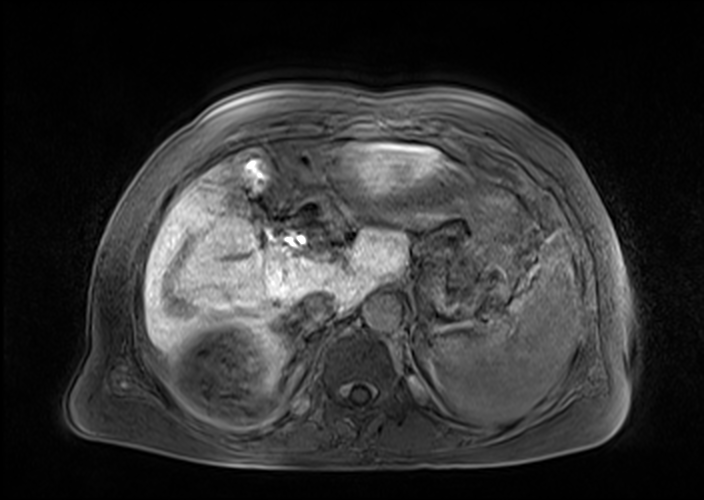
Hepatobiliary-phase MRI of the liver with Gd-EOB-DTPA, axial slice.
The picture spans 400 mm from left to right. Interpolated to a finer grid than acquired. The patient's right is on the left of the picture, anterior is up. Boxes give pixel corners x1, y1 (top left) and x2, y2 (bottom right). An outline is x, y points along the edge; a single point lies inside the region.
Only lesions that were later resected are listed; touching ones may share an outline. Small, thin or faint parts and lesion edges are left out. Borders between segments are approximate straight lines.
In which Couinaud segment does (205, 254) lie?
S5.
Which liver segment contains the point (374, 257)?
S1.
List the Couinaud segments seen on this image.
S1, S3, S5 and S6.
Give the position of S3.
Outline 350,138 433,144 447,154 449,161 402,183 389,193 376,195 362,189 344,173 342,152.
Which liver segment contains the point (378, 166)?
S3.
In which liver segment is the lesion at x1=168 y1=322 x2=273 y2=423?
S6.
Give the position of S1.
Outline 362,228 403,232 409,240 409,261 393,281 376,285 344,311 336,305 331,293 310,289 310,278 318,262 339,258.
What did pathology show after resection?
Hepatocellular carcinoma following transcatheter arterial chemoembolization treatment.